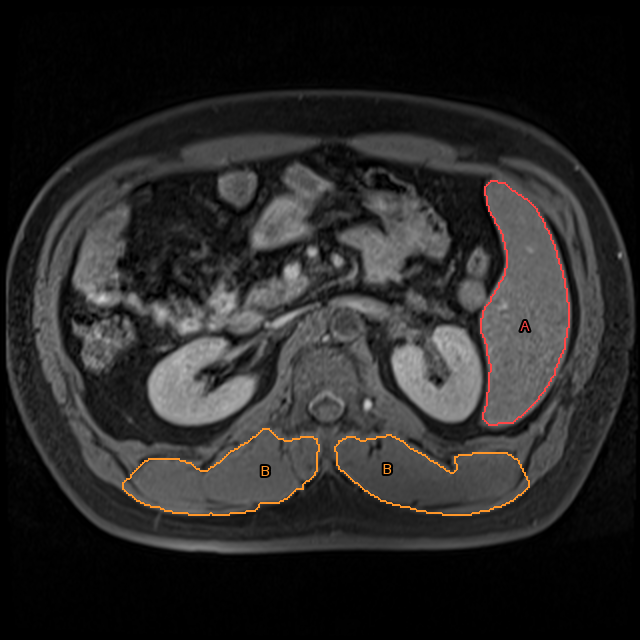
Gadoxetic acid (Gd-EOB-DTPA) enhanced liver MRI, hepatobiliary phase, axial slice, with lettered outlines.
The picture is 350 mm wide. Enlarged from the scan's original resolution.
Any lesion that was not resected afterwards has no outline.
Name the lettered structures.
A: spleen
B: paraspinal muscle group (erector spinae)